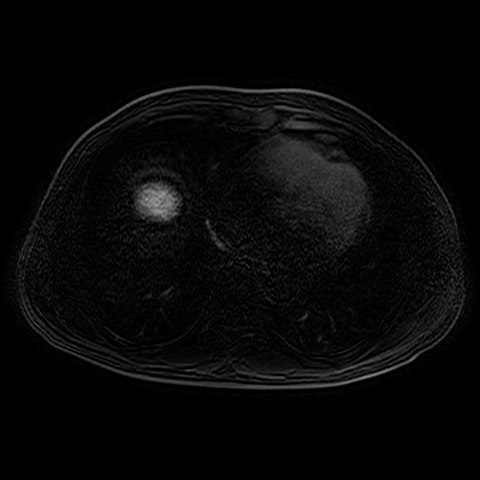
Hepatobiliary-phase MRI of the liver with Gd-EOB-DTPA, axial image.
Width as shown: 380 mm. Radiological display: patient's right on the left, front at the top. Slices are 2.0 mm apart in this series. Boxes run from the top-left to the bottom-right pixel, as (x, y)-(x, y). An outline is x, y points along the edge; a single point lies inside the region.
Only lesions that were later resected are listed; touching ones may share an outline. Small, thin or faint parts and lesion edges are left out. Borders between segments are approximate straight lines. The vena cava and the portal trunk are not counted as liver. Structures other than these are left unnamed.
The liver occupies (138, 185)-(175, 218).